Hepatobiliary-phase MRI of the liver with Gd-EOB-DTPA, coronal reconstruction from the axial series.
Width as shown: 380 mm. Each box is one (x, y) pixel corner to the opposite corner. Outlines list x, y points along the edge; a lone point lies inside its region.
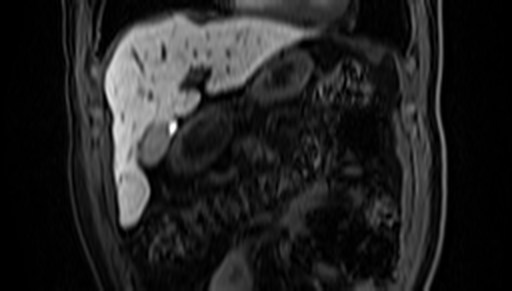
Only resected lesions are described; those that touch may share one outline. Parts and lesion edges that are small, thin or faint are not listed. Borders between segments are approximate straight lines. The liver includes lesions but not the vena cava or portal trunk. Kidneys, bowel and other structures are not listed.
{"liver": "outline 175,12 192,24 213,24 233,16 266,16 319,31 279,47 234,88 209,92 212,69 190,68 179,87 199,94 195,107 171,120 153,120 133,150 149,192 139,217 124,225 120,221 114,114 106,95 106,73 120,41 135,24"}